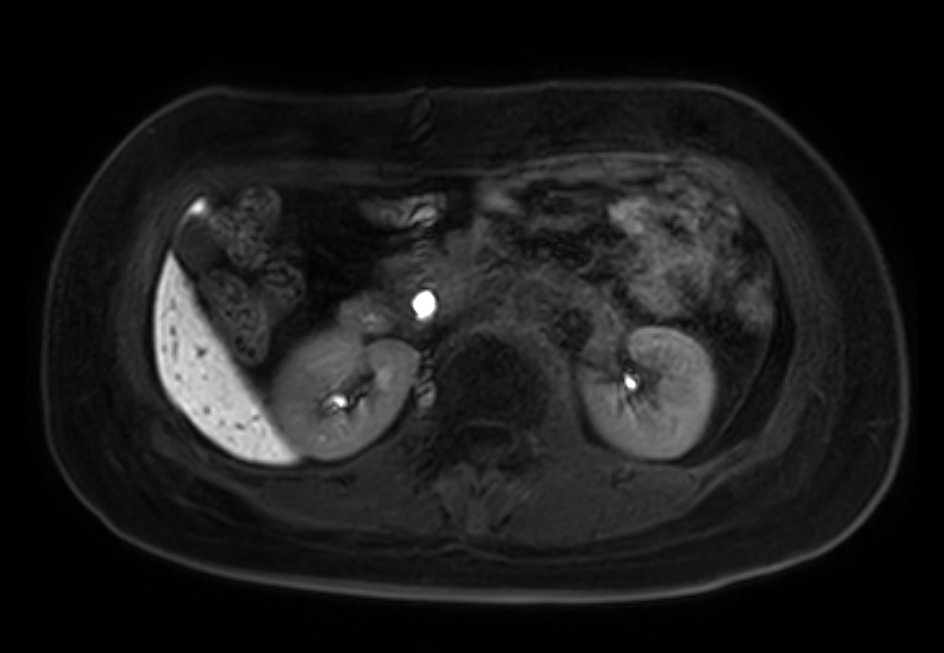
Liver MRI in the hepatobiliary phase after gadoxetic acid, axial image.
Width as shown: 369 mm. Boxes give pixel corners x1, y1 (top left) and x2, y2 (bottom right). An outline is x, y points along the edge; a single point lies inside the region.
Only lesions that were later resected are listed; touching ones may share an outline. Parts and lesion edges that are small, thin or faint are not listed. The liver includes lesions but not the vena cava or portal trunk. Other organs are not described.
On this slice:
- Liver: outline 170,259 182,275 197,315 287,458 266,460 235,452 202,429 167,388 159,363 155,310